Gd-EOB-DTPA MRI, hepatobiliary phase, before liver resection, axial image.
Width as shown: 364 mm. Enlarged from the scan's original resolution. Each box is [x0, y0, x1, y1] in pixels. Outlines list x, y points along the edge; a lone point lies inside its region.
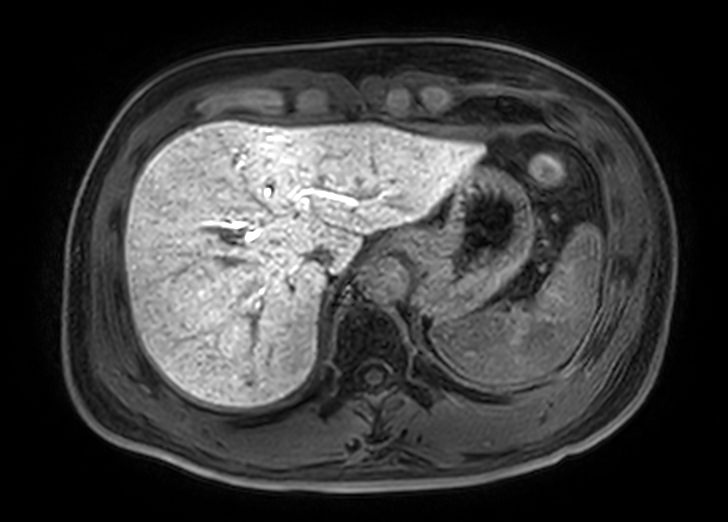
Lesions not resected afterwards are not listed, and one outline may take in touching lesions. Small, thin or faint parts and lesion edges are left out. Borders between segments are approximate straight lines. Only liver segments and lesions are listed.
On this slice:
- Segment 1: outline 324,226 339,228 361,236 361,245 357,253 341,271 332,271 332,254 325,247 314,243 314,234
- Segment 2: [284, 124, 481, 235]
- Segment 4: outline 216,122 283,128 307,231 164,149 176,138
- Segment 7: [128, 256, 323, 405]
- Segment 8: outline 162,150 261,206 242,205 225,220 221,239 226,244 234,248 257,246 275,214 311,234 315,245 307,255 299,257 128,271 126,226 130,202 146,166
This slice passes through no resected lesion.